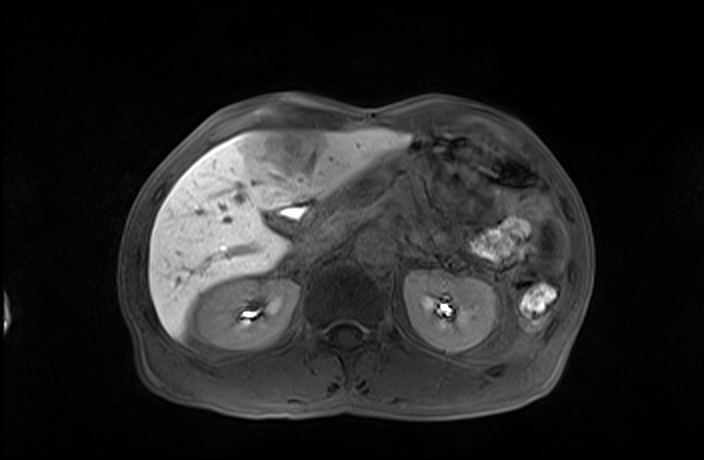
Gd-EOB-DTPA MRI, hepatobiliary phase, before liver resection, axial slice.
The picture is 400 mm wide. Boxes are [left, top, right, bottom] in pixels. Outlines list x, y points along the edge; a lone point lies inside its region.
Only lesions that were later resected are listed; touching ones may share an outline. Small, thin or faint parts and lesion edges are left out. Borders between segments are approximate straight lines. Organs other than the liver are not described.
{"segment III (left lateral section, inferior)": "[314, 128, 411, 199]", "segment IV (left medial section)": "outline 262,128 285,128 313,140 311,199 264,211 216,155 214,146 238,134", "segment V (right anterior section, inferior)": "outline 212,148 261,208 263,225 287,240 285,255 148,251 162,200 190,166", "segment VI (right posterior section, inferior)": "outline 148,252 255,254 281,256 281,259 277,267 261,275 230,279 202,293 191,308 183,339 174,341 164,331 152,305", "lesion": "[264, 136, 303, 163]; located in segment IV; longest diameter 23 mm here; hypointense to the surrounding liver"}